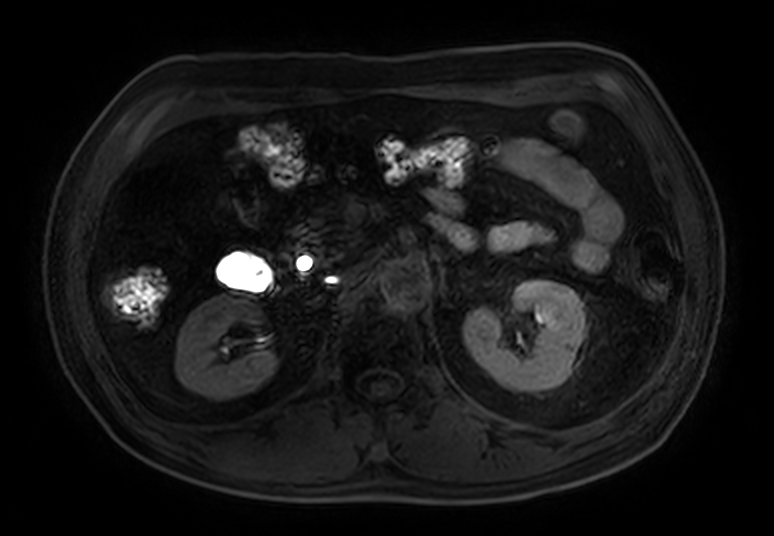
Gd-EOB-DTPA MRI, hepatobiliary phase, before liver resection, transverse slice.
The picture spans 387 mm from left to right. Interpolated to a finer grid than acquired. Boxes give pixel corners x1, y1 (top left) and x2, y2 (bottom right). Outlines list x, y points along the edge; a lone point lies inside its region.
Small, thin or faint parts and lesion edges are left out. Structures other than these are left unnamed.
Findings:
- Right paraspinal muscle group (erector spinae): x1=210 y1=394 x2=373 y2=479
- Left paraspinal muscle group (erector spinae): x1=386 y1=392 x2=553 y2=475